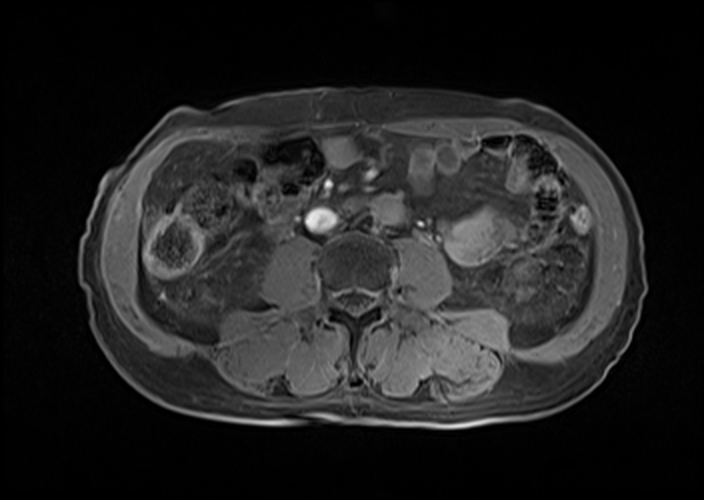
Liver MRI in the hepatobiliary phase after gadoxetic acid, axial slice.
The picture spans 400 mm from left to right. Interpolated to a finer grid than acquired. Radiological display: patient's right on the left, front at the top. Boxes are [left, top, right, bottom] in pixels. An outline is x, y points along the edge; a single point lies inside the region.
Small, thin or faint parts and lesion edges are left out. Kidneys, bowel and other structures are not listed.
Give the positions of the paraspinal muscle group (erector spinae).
Right paraspinal muscle group (erector spinae): [222, 328, 337, 395]. The left paraspinal muscle group (erector spinae) is seen at [368, 316, 497, 399].